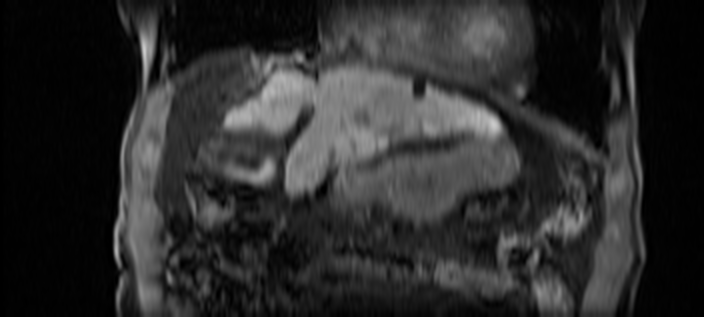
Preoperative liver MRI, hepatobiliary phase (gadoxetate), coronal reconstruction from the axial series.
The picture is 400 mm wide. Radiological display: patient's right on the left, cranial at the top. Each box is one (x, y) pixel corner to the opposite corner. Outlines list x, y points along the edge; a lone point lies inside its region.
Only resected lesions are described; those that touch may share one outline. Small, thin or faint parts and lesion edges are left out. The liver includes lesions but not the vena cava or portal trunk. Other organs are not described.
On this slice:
- Liver: outline 343,63 428,79 447,95 484,106 499,125 494,131 391,136 378,152 356,163 331,157 335,167 319,175 315,194 293,200 286,188 286,165 308,130 314,107 299,110 288,131 225,131 228,117 235,106 257,100 281,69 316,79
This slice passes through no resected lesion.